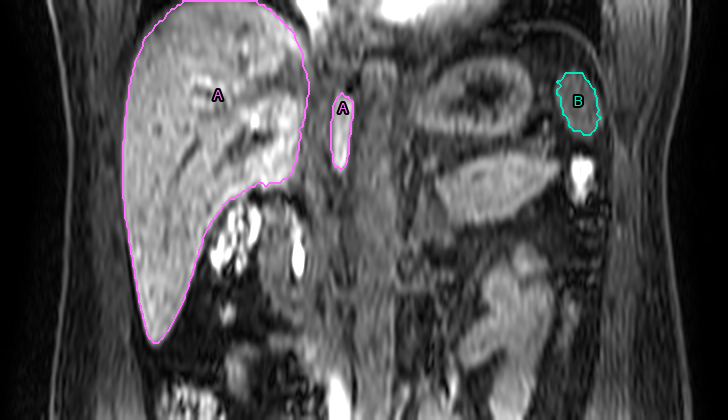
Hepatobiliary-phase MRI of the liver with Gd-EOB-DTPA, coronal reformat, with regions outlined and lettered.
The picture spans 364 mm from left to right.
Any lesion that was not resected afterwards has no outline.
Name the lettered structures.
A: liver
B: spleen